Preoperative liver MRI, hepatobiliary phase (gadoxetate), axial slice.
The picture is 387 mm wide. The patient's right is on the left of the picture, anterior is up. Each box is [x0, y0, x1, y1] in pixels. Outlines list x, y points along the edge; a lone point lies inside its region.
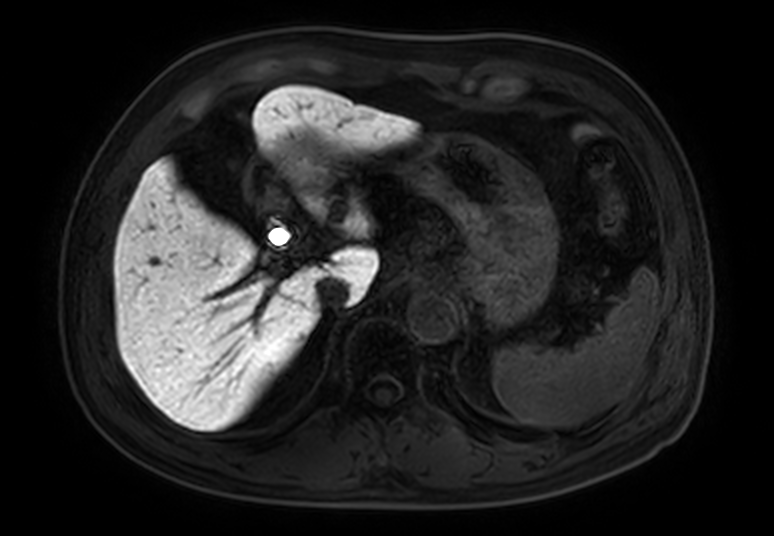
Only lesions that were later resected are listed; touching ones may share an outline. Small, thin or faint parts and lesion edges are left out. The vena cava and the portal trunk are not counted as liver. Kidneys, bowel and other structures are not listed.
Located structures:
- Liver: outline 172,156 179,183 253,242 248,282 285,282 348,250 375,252 379,260 375,279 357,301 350,301 341,279 317,284 315,321 301,341 292,341 255,382 235,419 215,429 186,425 158,409 126,371 120,351 118,238 140,184 and outline 280,82 305,82 318,90 339,92 347,96 350,104 405,118 409,131 399,141 376,151 355,139 320,135 315,129 288,129 277,138 270,153 250,127 250,108
- Spleen: outline 640,266 647,266 655,278 655,323 645,351 619,393 601,411 563,425 524,423 508,411 494,393 496,354 506,348 529,348 536,354 575,352 606,327 608,312 626,297
This slice passes through no resected lesion.